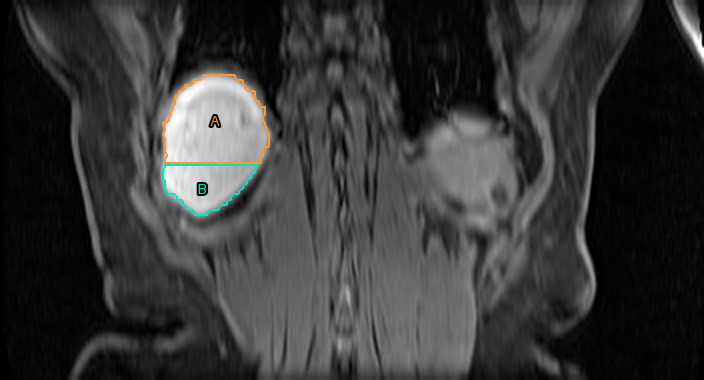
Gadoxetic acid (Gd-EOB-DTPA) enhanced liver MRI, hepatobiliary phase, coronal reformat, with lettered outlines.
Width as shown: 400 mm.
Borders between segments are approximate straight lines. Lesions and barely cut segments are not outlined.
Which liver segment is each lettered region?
A: segment VII
B: segment VI